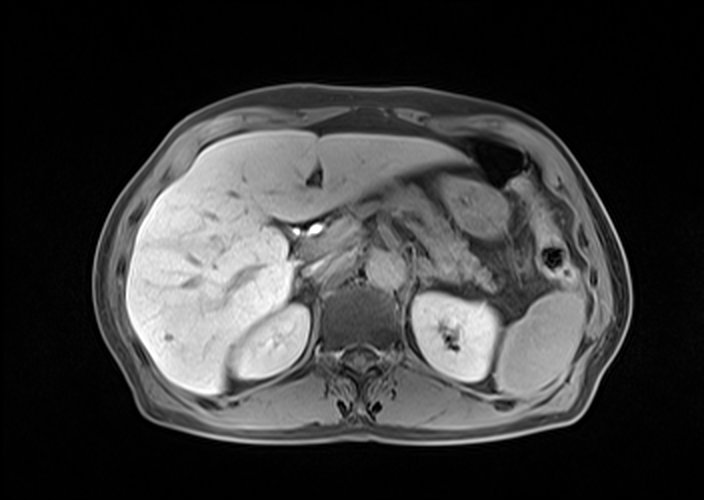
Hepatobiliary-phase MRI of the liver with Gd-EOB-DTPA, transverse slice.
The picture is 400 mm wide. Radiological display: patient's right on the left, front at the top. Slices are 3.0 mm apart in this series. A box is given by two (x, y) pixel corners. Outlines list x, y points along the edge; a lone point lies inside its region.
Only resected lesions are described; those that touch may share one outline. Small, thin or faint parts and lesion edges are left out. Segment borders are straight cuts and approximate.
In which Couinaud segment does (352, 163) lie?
Segment III.
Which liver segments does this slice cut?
Segments III, IV, V and VI.
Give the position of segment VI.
Outline (284, 288) (289, 288) (287, 297) (256, 319) (229, 346) (223, 362) (221, 393) (196, 395) (172, 383) (160, 371) (134, 329).
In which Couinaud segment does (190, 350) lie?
Segment VI.
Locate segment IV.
Outline (276, 130) (309, 132) (319, 138) (319, 163) (305, 180) (310, 188) (319, 188) (323, 192) (323, 211) (317, 215) (295, 221) (277, 215) (268, 219) (194, 165) (200, 154) (216, 142) (240, 134).